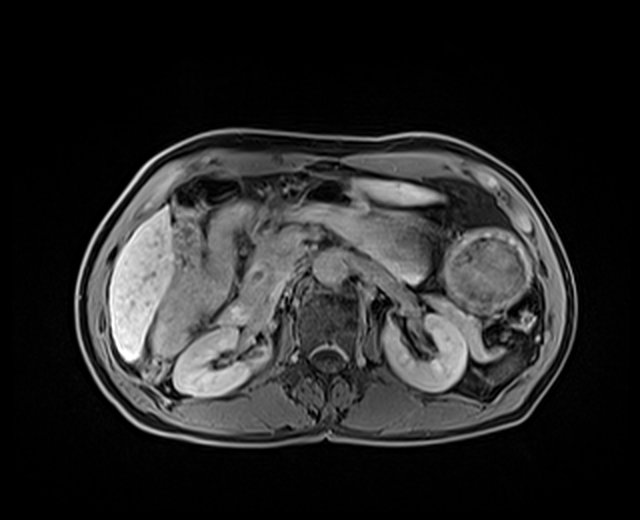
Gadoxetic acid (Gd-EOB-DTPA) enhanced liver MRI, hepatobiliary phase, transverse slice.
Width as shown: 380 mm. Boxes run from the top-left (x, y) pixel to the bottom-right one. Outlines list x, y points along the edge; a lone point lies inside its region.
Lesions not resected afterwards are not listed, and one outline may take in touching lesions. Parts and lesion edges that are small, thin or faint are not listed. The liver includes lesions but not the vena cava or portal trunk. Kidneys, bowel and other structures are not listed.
{"liver": "(110, 204) to (173, 363) and (348, 176) to (447, 205)", "right paraspinal muscle group": "(176, 380) to (325, 431)", "left paraspinal muscle group": "(334, 386) to (477, 433)"}
This slice passes through no resected lesion.